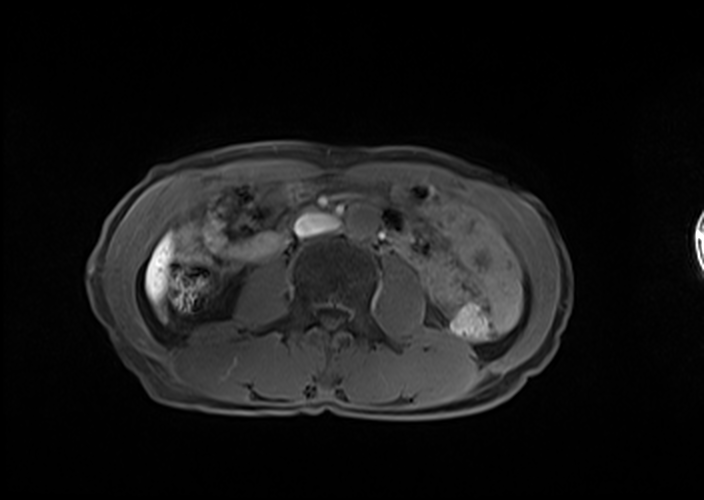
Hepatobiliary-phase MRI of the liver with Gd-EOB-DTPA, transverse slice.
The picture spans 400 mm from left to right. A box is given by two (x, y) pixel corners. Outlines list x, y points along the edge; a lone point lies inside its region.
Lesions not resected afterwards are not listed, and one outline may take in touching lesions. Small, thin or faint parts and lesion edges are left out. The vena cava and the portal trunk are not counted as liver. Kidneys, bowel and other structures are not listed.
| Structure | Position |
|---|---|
| liver | outline (166, 232) (171, 232) (169, 281) (161, 301) (154, 303) (148, 297) (146, 291) (146, 270) (148, 264) (152, 261) (152, 254) (160, 238) |
| right paraspinal muscle group (erector spinae) | outline (254, 336) (273, 336) (282, 346) (294, 340) (313, 342) (315, 363) (299, 393) (264, 395) (255, 385) (248, 385) (247, 399) (208, 397) (176, 373) (182, 354) |
| left paraspinal muscle group (erector spinae) | outline (384, 340) (411, 342) (438, 356) (463, 356) (471, 364) (469, 381) (457, 397) (435, 405) (416, 405) (411, 395) (389, 401) (352, 397) (336, 369) (340, 354) (368, 342) (372, 354) (381, 354) |
No resected lesion lies on this slice.